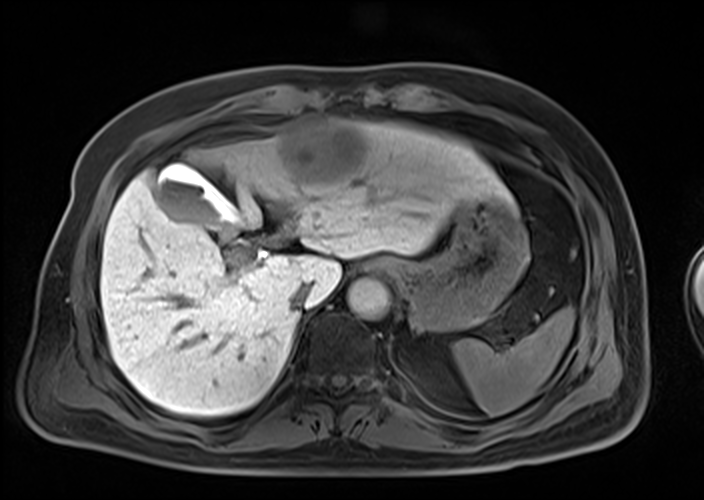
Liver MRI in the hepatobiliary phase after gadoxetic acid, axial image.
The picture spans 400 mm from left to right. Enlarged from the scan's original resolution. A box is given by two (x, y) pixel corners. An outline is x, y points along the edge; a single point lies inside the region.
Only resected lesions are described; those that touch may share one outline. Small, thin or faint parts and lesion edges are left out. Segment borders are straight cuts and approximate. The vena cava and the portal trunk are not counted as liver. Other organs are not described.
The liver is seen at (100, 170)-(343, 417) and (180, 120)-(517, 259). The spleen occupies outline (562, 310) (573, 314) (573, 329) (545, 379) (515, 407) (501, 413) (482, 407) (458, 371) (452, 357) (454, 346) (471, 338) (496, 352) (517, 348). The hepatic lesion lies at (276, 120)-(367, 185), lying in S3, measuring 53 mm on this slice, hypointense relative to the liver.